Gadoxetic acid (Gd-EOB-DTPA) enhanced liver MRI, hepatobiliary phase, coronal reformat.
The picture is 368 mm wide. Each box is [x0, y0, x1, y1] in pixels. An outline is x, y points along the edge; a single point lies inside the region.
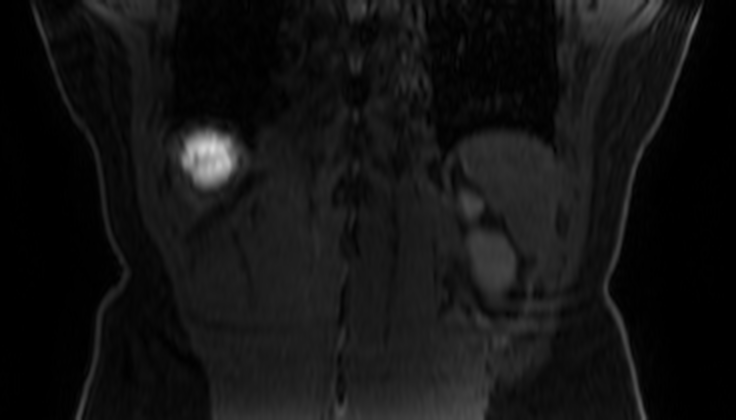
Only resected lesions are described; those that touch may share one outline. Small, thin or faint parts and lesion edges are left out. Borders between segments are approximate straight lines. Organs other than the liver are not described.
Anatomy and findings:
- Couinaud segment VII: (201, 164)